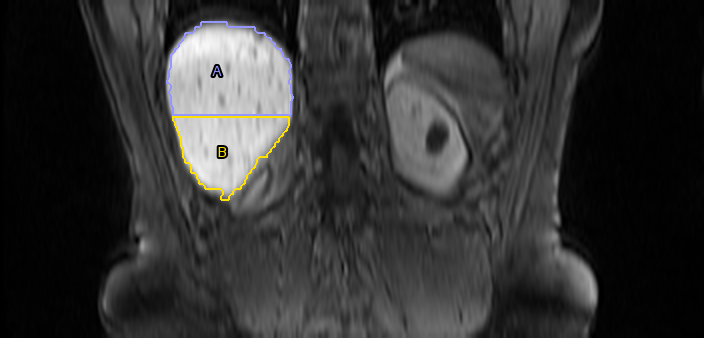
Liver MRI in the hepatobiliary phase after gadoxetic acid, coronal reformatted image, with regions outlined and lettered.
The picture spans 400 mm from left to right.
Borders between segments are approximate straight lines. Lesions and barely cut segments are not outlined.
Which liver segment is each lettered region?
A: segment VII
B: segment VI